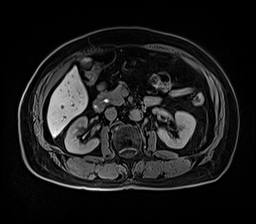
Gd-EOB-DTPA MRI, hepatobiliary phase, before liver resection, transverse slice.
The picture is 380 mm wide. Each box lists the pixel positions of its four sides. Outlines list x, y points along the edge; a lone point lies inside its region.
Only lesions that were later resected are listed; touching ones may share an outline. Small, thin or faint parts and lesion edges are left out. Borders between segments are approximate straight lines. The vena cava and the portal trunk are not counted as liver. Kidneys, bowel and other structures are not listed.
Located structures:
- Liver: outline (74, 67) (76, 67) (80, 81) (86, 92) (87, 101) (84, 108) (78, 114) (75, 115) (55, 136) (53, 136) (50, 131) (47, 120) (50, 100) (56, 88)
- Right paraspinal muscle group: outline (70, 158) (82, 159) (92, 162) (96, 165) (107, 162) (116, 163) (124, 167) (125, 172) (118, 172) (117, 176) (114, 179) (105, 179) (97, 174) (95, 178) (91, 179) (82, 177) (69, 169) (68, 160)
- Left paraspinal muscle group: outline (149, 158) (155, 158) (163, 162) (174, 159) (187, 159) (189, 161) (189, 168) (183, 172) (174, 175) (164, 174) (160, 175) (158, 177) (143, 177) (141, 174) (142, 172) (135, 170) (134, 167) (138, 162) (146, 163) (147, 159)
No resected lesion lies on this slice.